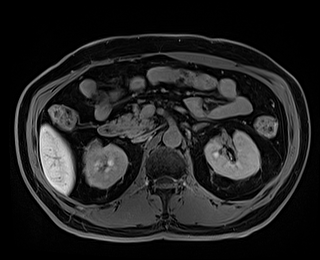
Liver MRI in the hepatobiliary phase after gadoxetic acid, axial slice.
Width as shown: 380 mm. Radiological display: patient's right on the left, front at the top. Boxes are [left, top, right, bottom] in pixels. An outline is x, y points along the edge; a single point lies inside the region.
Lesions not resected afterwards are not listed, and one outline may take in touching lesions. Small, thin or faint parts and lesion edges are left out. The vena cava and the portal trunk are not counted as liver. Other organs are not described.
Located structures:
- Liver: [40, 126, 73, 193]
- Right paraspinal muscle group (erector spinae): [92, 192, 161, 226]
- Left paraspinal muscle group (erector spinae): [170, 192, 238, 225]
No lesion that was later resected is cut by this slice.